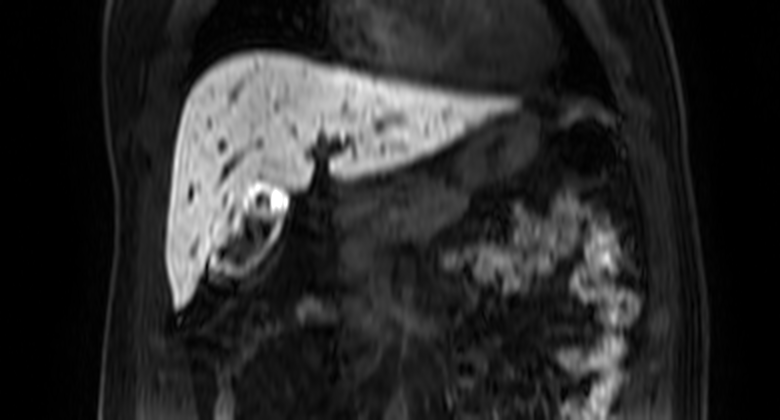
Gadoxetic acid (Gd-EOB-DTPA) enhanced liver MRI, hepatobiliary phase, coronal reformatted image.
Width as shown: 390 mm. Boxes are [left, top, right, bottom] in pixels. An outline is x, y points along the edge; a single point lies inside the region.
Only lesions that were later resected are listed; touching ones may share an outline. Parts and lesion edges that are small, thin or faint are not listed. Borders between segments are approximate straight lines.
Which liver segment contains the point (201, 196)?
Segment 5.
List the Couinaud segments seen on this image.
Segments 2, 3, 4, 5 and 8.
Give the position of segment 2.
Outline 322,64 338,64 347,72 366,72 379,80 418,80 421,84 444,84 447,88 508,92 521,102 518,111 495,115 454,139 322,139.